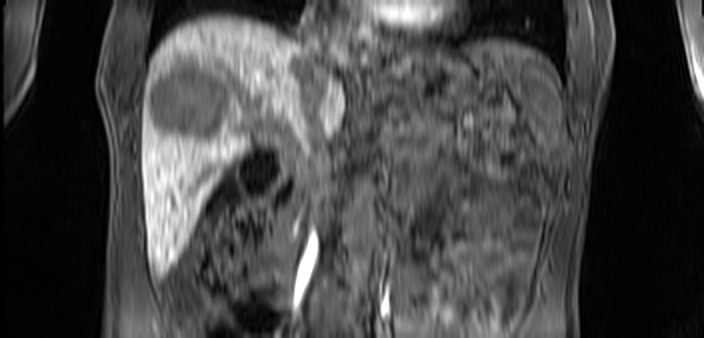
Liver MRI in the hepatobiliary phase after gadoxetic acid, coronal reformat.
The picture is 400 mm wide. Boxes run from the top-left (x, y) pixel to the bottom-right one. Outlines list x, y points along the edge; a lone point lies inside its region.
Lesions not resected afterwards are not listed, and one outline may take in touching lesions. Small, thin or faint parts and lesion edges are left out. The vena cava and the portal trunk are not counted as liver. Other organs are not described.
Anatomy and findings:
- Liver: (142, 11) to (311, 279) and (318, 79) to (345, 136)
- Spleen: (524, 69) to (561, 136)
- Focal liver lesion: (148, 53) to (229, 142); 55 mm across on this slice; hypointense to the surrounding liver